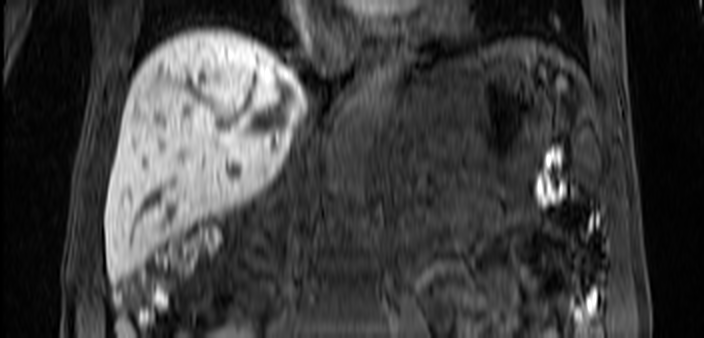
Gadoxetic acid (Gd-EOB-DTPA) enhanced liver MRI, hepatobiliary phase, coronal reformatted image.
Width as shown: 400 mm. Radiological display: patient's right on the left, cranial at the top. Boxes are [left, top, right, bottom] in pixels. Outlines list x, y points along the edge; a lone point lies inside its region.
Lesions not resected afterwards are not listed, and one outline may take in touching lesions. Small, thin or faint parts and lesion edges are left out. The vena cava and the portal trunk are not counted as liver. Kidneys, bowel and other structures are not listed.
The liver lies at outline 187,26 230,26 233,32 262,42 295,75 305,109 291,133 283,162 268,179 262,179 251,194 220,216 206,216 184,231 175,231 159,244 144,268 120,284 109,284 104,212 126,91 158,43 175,32 184,32 and point (446, 140). The spleen is seen at outline 579,137 592,137 593,146 597,149 597,157 599,159 597,165 597,178 592,179 590,184 583,184 582,180 578,178 576,172 577,169 582,167 580,163 576,162 574,157 576,143.